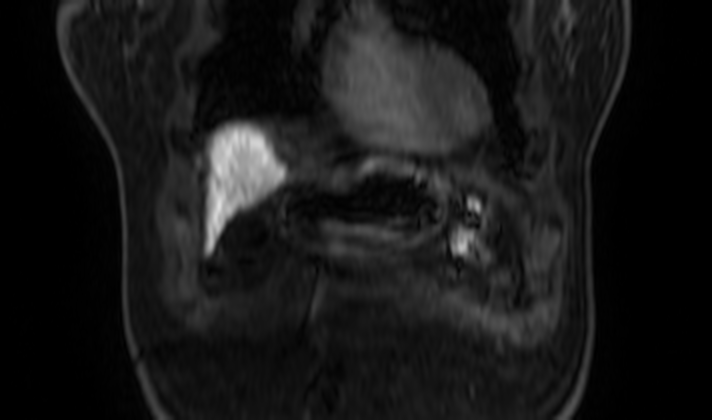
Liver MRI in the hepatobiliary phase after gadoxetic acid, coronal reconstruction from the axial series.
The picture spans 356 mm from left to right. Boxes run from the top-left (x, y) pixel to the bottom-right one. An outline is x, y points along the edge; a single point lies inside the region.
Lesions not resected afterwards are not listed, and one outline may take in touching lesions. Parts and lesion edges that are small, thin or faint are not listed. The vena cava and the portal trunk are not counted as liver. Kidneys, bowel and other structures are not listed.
The liver lies at (208, 128) to (283, 238).
This slice passes through no resected lesion.